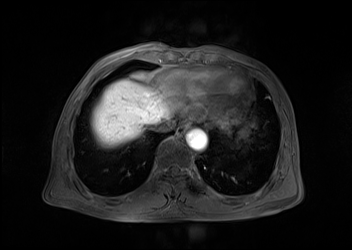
Preoperative liver MRI, hepatobiliary phase (gadoxetate), axial image.
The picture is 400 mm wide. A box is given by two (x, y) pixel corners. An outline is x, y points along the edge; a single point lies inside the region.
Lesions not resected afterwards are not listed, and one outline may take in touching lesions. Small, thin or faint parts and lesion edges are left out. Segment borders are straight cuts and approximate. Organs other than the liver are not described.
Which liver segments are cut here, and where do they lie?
Segment 2: (170, 90)-(176, 116). Segment 4 is seen at outline (133, 80) (145, 83) (153, 87) (159, 86) (170, 89) (170, 107) (168, 117) (161, 120) (160, 119) (149, 103) (149, 101) (146, 99) (138, 85) (136, 84). Segment 7 occupies outline (91, 121) (141, 126) (145, 127) (145, 131) (139, 137) (126, 142) (121, 146) (105, 147) (98, 142) (94, 136). Segment 8: outline (125, 76) (132, 78) (134, 83) (137, 85) (141, 93) (159, 118) (160, 120) (158, 122) (148, 123) (146, 126) (142, 126) (91, 120) (90, 112) (92, 111) (102, 90) (111, 82).